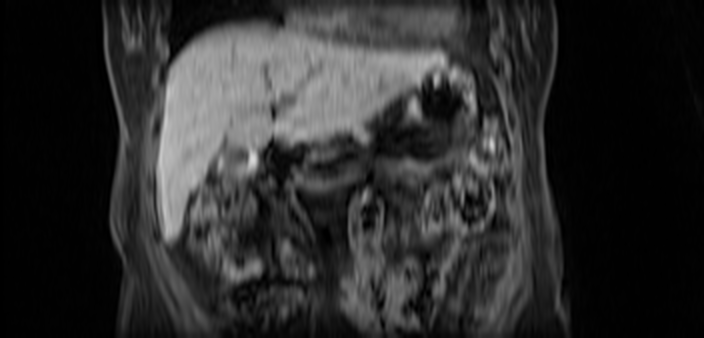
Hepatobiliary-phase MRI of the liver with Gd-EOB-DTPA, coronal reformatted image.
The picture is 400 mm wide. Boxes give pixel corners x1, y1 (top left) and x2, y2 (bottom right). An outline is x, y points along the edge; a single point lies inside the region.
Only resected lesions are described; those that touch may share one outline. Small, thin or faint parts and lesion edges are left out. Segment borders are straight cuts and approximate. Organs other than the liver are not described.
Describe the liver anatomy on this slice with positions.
Couinaud segment II lies at outline 305,47 335,48 337,53 362,53 365,58 420,58 423,63 436,63 437,67 427,68 420,78 413,78 404,89 397,91 397,98 389,99 386,105 295,105. Couinaud segment III: outline 293,105 381,106 381,109 376,115 369,115 362,126 347,126 344,131 333,131 330,136 315,136 312,142 277,142 272,136 272,128 280,112. Couinaud segment IV occupies outline 223,26 254,26 265,37 290,37 293,42 305,43 293,99 275,101 271,141 260,147 218,142 210,135 216,122 203,115 198,104 198,96 214,83 212,70 222,61. Couinaud segment V occupies outline 159,132 209,132 211,137 217,138 217,157 207,165 201,183 187,191 181,230 177,233 179,241 171,242 169,246 160,230 160,212 156,204. Couinaud segment VIII occupies outline 207,32 221,32 221,61 218,68 211,70 213,83 197,96 197,104 201,114 208,116 215,125 210,131 162,131 164,91 174,59 180,56 182,48 188,48 191,42 204,37.
This slice passes through no resected lesion.